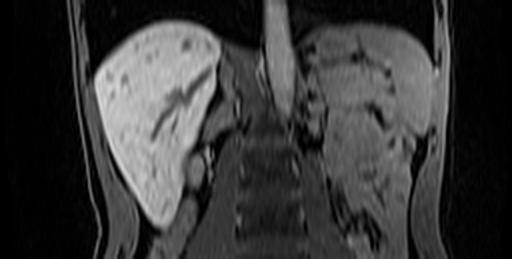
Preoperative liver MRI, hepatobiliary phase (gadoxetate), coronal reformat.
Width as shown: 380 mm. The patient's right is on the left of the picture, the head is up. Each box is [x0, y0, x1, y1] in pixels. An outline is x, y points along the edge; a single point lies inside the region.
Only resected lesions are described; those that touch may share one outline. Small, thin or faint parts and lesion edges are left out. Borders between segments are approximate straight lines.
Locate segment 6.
Outline 98,97 171,97 180,105 185,105 190,97 209,97 195,130 195,136 181,154 181,193 168,226 154,225 138,195 128,184 112,152.
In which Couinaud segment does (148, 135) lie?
Segment 6.
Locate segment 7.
Outline 163,20 198,24 215,37 219,55 215,61 211,95 190,96 188,92 173,92 171,96 98,96 96,74 100,65 135,32 141,32 149,24 161,24.
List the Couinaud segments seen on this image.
Segments 6 and 7.
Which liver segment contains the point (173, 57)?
Segment 7.